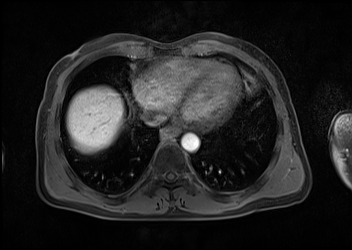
Liver MRI in the hepatobiliary phase after gadoxetic acid, transverse slice.
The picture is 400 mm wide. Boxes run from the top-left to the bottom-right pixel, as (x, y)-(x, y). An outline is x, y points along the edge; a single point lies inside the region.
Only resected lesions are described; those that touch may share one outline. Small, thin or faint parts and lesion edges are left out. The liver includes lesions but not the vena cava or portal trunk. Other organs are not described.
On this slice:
- Liver: (67, 86)-(124, 150)
This slice passes through no resected lesion.